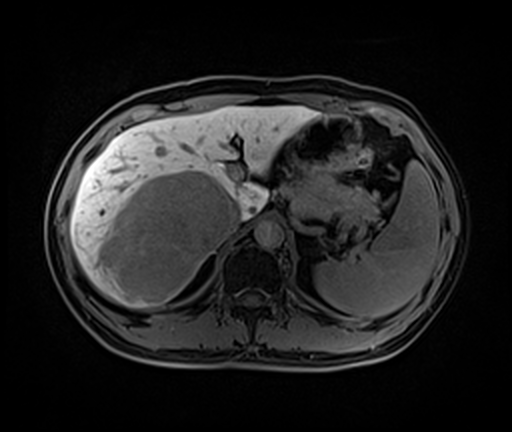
Preoperative liver MRI, hepatobiliary phase (gadoxetate), axial image.
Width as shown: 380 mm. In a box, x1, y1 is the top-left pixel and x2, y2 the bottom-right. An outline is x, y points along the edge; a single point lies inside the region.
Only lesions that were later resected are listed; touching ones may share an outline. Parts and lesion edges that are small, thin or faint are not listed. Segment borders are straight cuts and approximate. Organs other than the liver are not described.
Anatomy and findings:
- Segment I (caudate lobe): outline 222,178 229,178 236,184 253,182 265,188 267,190 267,201 257,213 247,219 242,219 240,206 224,189 220,181
- Segment III (left lateral section, inferior): outline 238,106 303,106 313,110 315,115 279,144 267,167 258,173 252,171 244,159 244,140 238,133
- Segment IV (left medial section): outline 224,106 237,106 237,131 229,140 229,147 237,155 233,159 224,159 221,162 225,177 220,179 174,118 203,114
- Segment VII (right posterior section, superior): outline 78,198 227,210 239,212 239,219 231,233 211,250 189,281 169,301 157,305 132,307 100,289 78,259 72,241 72,214
- Segment VIII (right anterior section, superior): outline 164,118 175,120 207,165 215,172 223,189 237,202 239,211 78,197 84,174 114,138 134,126
- Lesion: outline 166,172 201,172 213,176 237,204 239,217 229,226 219,245 211,250 189,281 169,301 157,305 132,307 120,295 114,282 100,271 98,256 140,186 146,180; lying in segment VII, extending into segment VIII; longest diameter 115 mm here; darker than the surrounding parenchyma